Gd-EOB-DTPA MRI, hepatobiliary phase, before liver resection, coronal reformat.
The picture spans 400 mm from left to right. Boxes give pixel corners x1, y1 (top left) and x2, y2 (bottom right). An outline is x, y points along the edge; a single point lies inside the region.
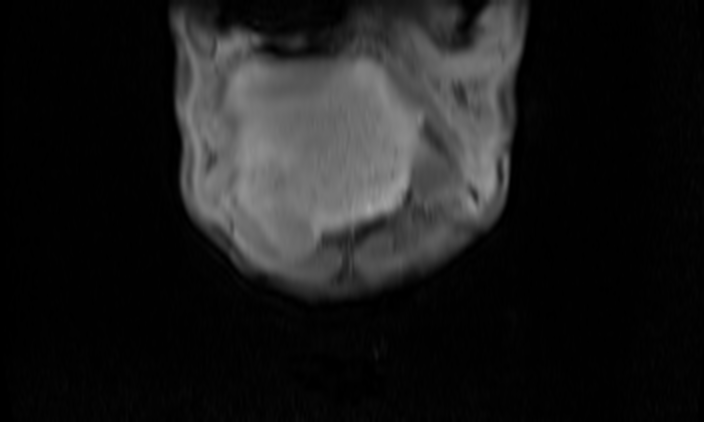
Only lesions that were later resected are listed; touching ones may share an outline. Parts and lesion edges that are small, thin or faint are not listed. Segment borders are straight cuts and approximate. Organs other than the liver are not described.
{"segment III (left lateral section, inferior)": "outline 419,110 425,122 423,130 433,138 433,162 424,163 422,168 407,168 406,164 410,159 402,156 398,143 394,141 394,133 400,130 402,111", "segment IV (left medial section)": "outline 251,63 269,69 276,84 337,63 366,63 393,75 401,111 393,141 411,169 405,199 360,226 325,231 310,252 278,257 258,230 270,188 266,127 230,83", "segment V (right anterior section, inferior)": "outline 237,126 265,127 263,156 269,188 265,191 261,225 250,210 242,209 244,201 240,186 232,177 234,164 230,159 238,156 234,143 240,138 230,133", "segment VIII (right anterior section, superior)": "outline 227,84 234,84 235,93 239,96 239,98 244,100 247,106 253,106 257,119 261,122 260,126 238,125 234,112 232,110 227,110 226,106 222,104 222,96"}